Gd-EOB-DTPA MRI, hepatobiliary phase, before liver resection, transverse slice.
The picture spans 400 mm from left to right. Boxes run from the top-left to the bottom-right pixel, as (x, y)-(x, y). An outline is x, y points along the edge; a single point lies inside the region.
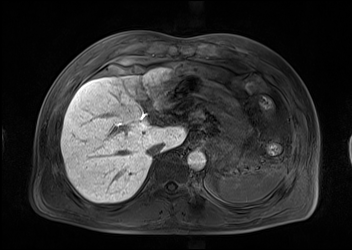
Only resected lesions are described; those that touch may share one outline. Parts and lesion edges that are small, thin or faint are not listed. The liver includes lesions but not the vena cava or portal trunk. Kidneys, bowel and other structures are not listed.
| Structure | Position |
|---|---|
| liver | box (61, 76)-(185, 202) and point (159, 71) |
| spleen | (218, 169)-(282, 200) |
No lesion that was later resected is cut by this slice.